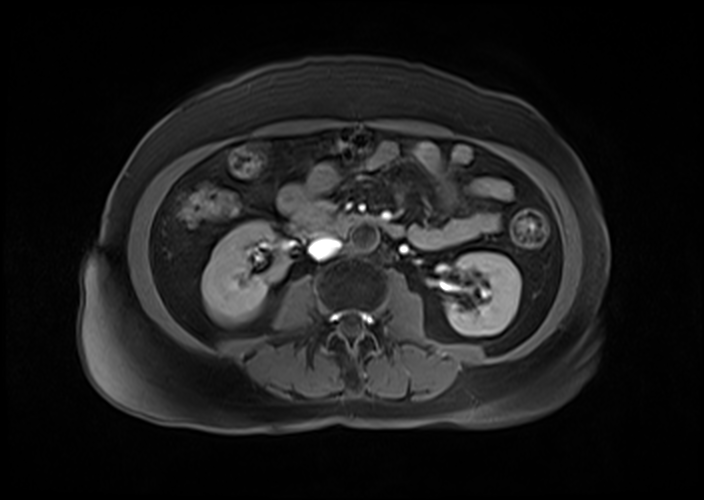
Liver MRI in the hepatobiliary phase after gadoxetic acid, transverse slice.
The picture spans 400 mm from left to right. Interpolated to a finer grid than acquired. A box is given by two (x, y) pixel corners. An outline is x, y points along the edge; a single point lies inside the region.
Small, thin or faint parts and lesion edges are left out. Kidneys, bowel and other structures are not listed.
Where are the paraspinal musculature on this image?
The right paraspinal musculature occupies outline (290, 342) (294, 350) (305, 348) (308, 368) (314, 367) (314, 358) (325, 348) (341, 368) (339, 375) (343, 378) (343, 389) (310, 397) (297, 389) (282, 389) (262, 379) (252, 369) (252, 360) (264, 346) (281, 348). The left paraspinal musculature occupies outline (398, 346) (421, 346) (426, 354) (441, 354) (455, 360) (459, 369) (433, 397) (414, 399) (411, 387) (403, 395) (384, 395) (370, 387) (366, 370) (380, 350) (391, 362).